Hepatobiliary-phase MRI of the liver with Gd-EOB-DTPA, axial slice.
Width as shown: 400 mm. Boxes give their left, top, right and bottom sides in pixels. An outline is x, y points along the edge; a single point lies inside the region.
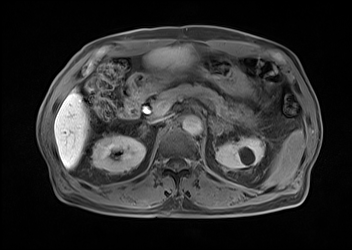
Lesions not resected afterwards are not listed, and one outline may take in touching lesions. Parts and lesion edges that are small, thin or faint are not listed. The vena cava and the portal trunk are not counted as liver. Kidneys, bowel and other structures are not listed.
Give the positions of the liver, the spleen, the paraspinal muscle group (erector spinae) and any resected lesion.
The liver occupies left=54, top=88, right=89, bottom=169 and left=144, top=44, right=196, bottom=69. The spleen occupies left=274, top=132, right=301, bottom=177. The right paraspinal muscle group (erector spinae) is seen at left=105, top=177, right=173, bottom=207. The left paraspinal muscle group (erector spinae) lies at left=181, top=177, right=242, bottom=207.